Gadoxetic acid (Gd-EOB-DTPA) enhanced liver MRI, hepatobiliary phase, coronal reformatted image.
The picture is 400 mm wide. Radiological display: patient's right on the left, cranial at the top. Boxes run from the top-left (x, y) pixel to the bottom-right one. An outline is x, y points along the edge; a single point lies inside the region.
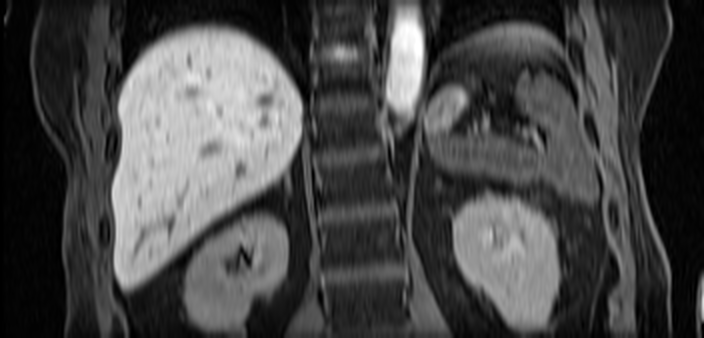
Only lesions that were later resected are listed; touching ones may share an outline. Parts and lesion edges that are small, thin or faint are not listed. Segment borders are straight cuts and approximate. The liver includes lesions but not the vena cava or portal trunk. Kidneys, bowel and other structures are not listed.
{"liver": "(110, 26) to (301, 289)", "spleen": "outline 523,74 546,74 567,96 579,146 597,175 590,200 564,194 546,173 449,168 432,146 441,137 496,137 507,148 526,148 545,158 546,128 524,109 516,88"}
This slice passes through no resected lesion.